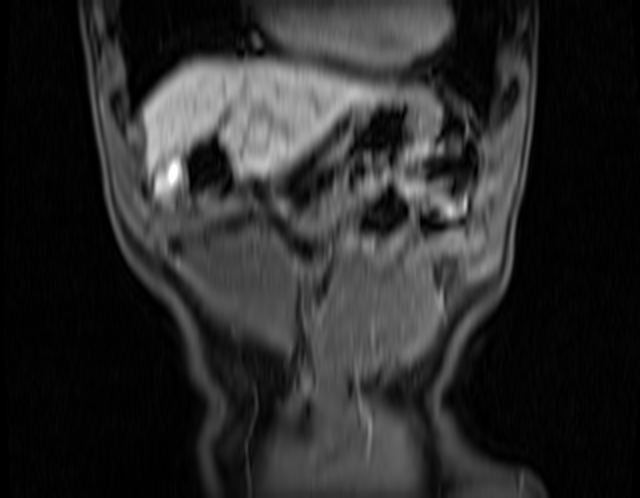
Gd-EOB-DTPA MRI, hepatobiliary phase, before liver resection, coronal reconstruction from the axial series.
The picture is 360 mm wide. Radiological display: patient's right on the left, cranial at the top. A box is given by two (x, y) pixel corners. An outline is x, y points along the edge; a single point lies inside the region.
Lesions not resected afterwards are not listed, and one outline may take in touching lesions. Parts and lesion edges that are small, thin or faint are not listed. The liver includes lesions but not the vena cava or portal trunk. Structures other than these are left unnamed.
The liver occupies outline (195, 62) (354, 68) (374, 75) (369, 85) (389, 98) (335, 117) (335, 129) (321, 138) (325, 147) (301, 155) (280, 180) (235, 180) (219, 131) (195, 136) (188, 148) (173, 150) (174, 161) (149, 167) (144, 101) (159, 81).
No lesion that was later resected is cut by this slice.